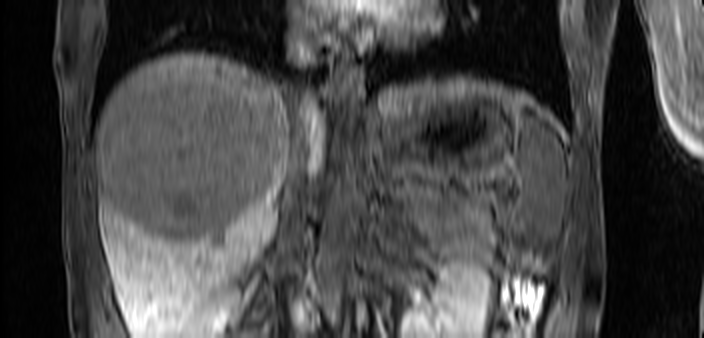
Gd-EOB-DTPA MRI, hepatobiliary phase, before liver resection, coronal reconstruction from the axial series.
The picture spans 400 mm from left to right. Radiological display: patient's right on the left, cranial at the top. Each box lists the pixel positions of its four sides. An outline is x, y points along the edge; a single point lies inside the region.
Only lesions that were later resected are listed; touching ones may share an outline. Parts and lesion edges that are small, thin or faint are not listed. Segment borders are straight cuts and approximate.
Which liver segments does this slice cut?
Segments I, II, VI and VII.
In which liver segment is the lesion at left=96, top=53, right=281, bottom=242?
Segment VII, partly also segment VI.
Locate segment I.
Outline (311, 90) (315, 91) (315, 98) (327, 117) (325, 167) (318, 173) (309, 173) (306, 167) (310, 154) (304, 146) (306, 128) (300, 114) (300, 101).
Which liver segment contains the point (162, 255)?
Segment VI.
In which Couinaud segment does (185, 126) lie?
Segment VII.
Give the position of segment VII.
Outline (161, 53) (210, 53) (240, 63) (243, 74) (258, 74) (265, 85) (273, 85) (289, 117) (287, 178) (278, 200) (98, 199) (96, 128) (102, 101) (112, 98) (114, 85) (129, 69).
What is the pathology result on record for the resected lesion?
Hepatocellular carcinoma.